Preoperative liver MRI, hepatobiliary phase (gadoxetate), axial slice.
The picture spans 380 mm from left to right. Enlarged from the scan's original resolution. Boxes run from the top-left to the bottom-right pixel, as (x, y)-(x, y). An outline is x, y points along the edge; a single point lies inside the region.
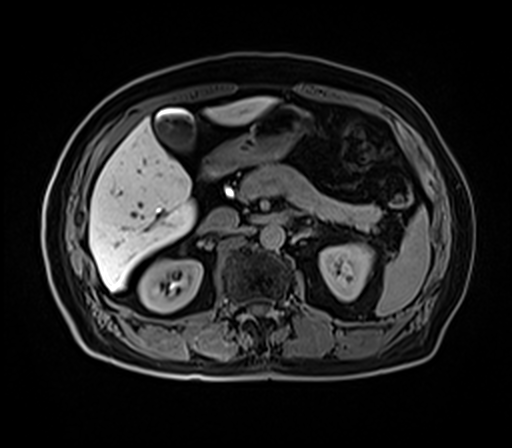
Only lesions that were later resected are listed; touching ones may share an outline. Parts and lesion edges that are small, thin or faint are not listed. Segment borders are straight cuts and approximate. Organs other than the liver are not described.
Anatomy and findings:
- Segment III: (206, 96)-(275, 123)
- Segment V: (92, 120)-(193, 213)
- Segment VI: (90, 210)-(193, 291)
This slice passes through no resected lesion.